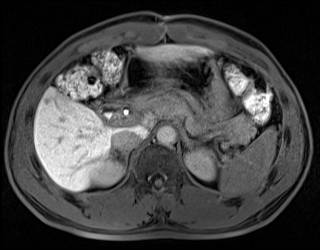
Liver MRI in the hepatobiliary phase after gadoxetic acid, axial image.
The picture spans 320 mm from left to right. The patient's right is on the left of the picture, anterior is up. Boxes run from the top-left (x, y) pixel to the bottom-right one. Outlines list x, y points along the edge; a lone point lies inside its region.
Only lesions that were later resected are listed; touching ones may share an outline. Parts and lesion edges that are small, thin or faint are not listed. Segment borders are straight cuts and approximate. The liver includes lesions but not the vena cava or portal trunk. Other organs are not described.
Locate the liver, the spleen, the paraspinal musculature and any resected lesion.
The liver occupies outline 50,87 67,99 90,109 105,127 114,131 110,136 110,144 102,160 102,166 90,178 88,185 80,190 72,190 57,183 44,167 36,151 34,142 35,117 39,103 44,93 and point (142, 131) and outline 166,44 198,46 206,49 206,52 197,54 190,58 178,58 168,61 153,61 144,58 137,50 140,47 154,47. The spleen lies at outline 270,127 274,128 276,131 276,139 272,158 266,173 249,190 242,193 226,193 221,188 221,169 246,151. Right paraspinal musculature: outline 127,188 133,190 134,205 138,204 145,195 153,199 153,210 148,213 147,220 144,219 132,226 117,226 100,223 85,214 86,208 95,207 125,191. The left paraspinal musculature is seen at outline 186,185 224,205 234,207 235,212 230,217 212,224 195,224 194,220 173,220 169,216 171,212 163,208 165,196 167,194 178,205 182,206 184,202 182,192. The lesion is seen at outline 47,95 48,96 50,96 51,97 51,101 50,102 49,102 47,104 45,104 44,103 44,99 46,97 46,96, lying in segment V, 10 mm across on this slice, hypointense to the surrounding liver.